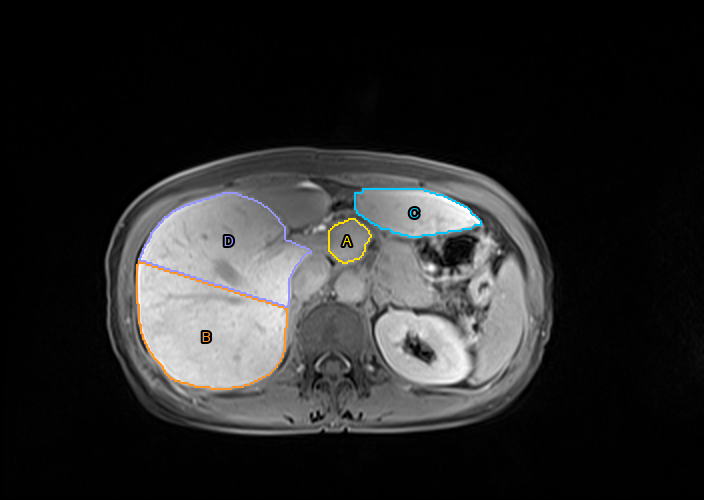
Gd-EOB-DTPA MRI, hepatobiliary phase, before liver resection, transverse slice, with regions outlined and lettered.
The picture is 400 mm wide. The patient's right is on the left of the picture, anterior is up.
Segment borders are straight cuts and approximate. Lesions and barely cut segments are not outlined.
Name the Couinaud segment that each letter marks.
A: S1
B: S6
C: S3
D: S5